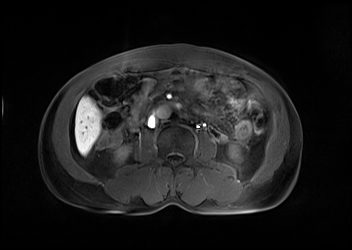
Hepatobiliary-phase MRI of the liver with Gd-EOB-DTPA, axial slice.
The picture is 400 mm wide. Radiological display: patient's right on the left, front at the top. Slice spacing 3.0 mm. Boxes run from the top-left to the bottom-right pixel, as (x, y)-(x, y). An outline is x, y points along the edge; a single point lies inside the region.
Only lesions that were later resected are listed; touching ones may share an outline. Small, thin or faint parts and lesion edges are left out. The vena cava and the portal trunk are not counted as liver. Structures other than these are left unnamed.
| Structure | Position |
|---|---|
| liver | outline (83, 96) (88, 96) (93, 100) (101, 114) (99, 134) (86, 155) (82, 155) (79, 151) (75, 138) (75, 118) (80, 100) |
| right back muscle group (paraspinal) | outline (143, 167) (149, 167) (148, 171) (154, 174) (160, 169) (171, 173) (171, 186) (160, 200) (147, 204) (136, 195) (129, 196) (127, 201) (119, 201) (105, 190) (104, 185) (108, 180) (128, 177) |
| left back muscle group (paraspinal) | outline (196, 169) (217, 170) (225, 174) (228, 180) (235, 180) (241, 187) (239, 196) (231, 202) (205, 198) (196, 204) (189, 204) (182, 200) (182, 196) (174, 189) (175, 176) (178, 171) (190, 170) (194, 177) |
No resected lesion lies on this slice.